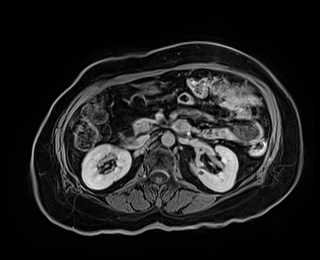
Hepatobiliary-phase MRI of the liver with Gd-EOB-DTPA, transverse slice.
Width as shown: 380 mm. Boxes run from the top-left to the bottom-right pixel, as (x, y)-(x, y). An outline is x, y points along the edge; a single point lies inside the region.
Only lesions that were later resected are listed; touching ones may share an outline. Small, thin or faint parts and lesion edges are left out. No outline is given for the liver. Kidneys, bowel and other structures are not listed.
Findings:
- Right paraspinal musculature: (106, 189)-(154, 212)
- Left paraspinal musculature: (162, 190)-(214, 213)